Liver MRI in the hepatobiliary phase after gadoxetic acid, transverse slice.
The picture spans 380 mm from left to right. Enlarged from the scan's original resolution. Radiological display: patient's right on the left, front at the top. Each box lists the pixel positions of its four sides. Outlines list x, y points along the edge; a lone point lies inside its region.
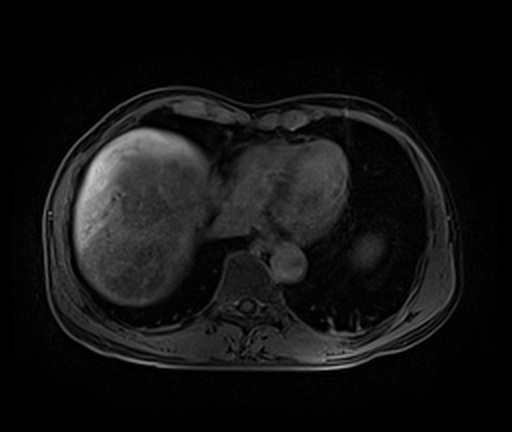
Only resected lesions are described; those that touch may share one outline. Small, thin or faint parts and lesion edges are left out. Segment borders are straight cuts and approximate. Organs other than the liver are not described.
S7 occupies left=76, top=206, right=203, bottom=303. S8: left=78, top=128, right=205, bottom=205. The hepatic lesion occupies left=84, top=154, right=201, bottom=303, in S7, extending into S8, measuring 118 mm on this slice, hypointense to the surrounding liver.